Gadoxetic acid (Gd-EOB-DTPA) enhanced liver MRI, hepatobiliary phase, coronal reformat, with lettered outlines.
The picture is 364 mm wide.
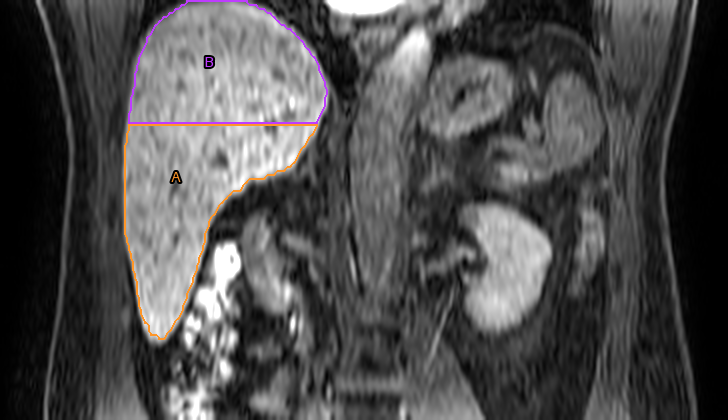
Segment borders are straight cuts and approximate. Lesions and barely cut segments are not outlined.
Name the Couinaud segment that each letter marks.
A: segment VI
B: segment VII